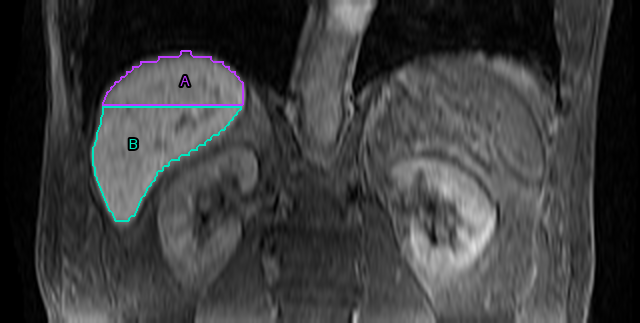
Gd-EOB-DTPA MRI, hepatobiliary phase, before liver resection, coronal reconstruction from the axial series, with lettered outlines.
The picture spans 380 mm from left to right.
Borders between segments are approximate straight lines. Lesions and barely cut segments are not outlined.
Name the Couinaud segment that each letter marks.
A: segment VII
B: segment VI